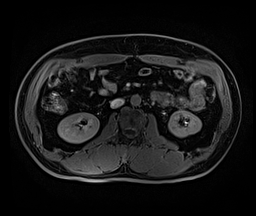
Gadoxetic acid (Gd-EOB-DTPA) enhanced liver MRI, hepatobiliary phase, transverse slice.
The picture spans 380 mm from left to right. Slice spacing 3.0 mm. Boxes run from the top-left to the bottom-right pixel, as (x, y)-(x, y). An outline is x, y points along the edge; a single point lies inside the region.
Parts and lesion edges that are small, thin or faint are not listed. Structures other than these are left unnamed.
The right back muscle group (paraspinal) lies at outline (106, 145) (115, 147) (126, 145) (126, 151) (122, 157) (119, 157) (118, 165) (114, 169) (92, 172) (70, 165) (69, 160) (76, 153) (85, 152) (87, 155) (89, 150). The left back muscle group (paraspinal) is seen at outline (133, 146) (149, 146) (153, 147) (155, 149) (158, 148) (162, 150) (166, 150) (166, 154) (170, 151) (179, 152) (183, 156) (183, 163) (178, 170) (165, 173) (152, 174) (147, 171) (137, 171) (133, 169) (131, 165) (130, 150).